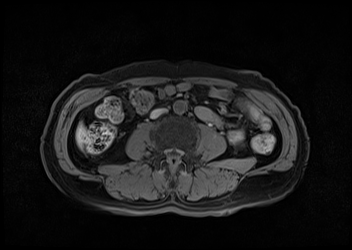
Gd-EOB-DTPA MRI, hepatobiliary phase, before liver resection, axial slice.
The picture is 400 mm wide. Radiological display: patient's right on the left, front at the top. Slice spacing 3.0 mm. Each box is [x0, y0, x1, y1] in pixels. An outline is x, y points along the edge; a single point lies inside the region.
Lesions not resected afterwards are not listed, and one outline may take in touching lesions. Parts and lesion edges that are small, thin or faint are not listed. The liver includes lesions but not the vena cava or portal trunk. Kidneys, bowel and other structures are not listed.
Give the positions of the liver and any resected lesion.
The liver lies at (80, 129).